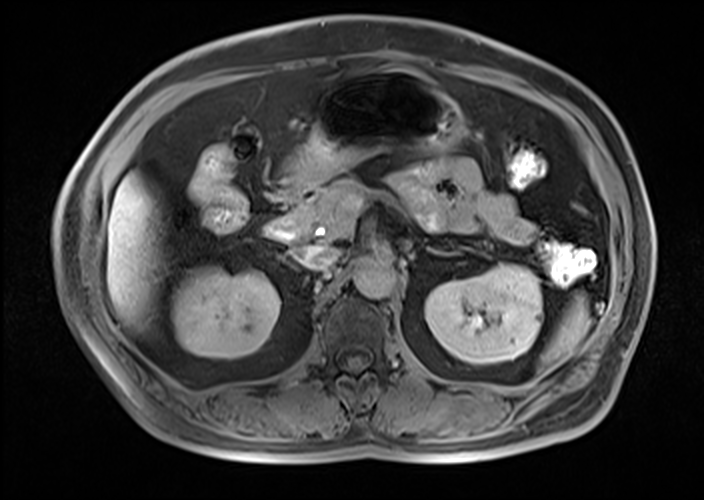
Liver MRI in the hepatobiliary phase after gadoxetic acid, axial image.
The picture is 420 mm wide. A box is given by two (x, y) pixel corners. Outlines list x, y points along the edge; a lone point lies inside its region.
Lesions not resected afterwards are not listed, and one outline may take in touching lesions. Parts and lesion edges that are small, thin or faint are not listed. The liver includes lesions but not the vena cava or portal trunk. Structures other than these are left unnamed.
The liver is seen at outline (128, 176) (137, 180) (149, 202) (145, 241) (133, 254) (139, 268) (141, 299) (131, 313) (118, 309) (108, 291) (108, 224) (112, 204). Spleen: outline (578, 298) (583, 302) (583, 307) (585, 308) (583, 331) (579, 334) (577, 341) (571, 346) (571, 349) (568, 349) (561, 355) (544, 359) (544, 354) (548, 346) (554, 341) (558, 330) (568, 323) (570, 314) (574, 313). The right paraspinal musculature lies at outline (294, 386) (321, 386) (328, 396) (340, 386) (351, 390) (355, 403) (341, 406) (345, 425) (331, 437) (319, 433) (258, 437) (238, 433) (212, 413) (212, 404) (226, 396) (263, 400). The left paraspinal musculature is seen at outline (402, 378) (415, 378) (436, 394) (485, 394) (505, 404) (507, 411) (493, 427) (463, 437) (442, 437) (435, 433) (394, 435) (374, 425) (374, 408) (364, 403) (364, 394) (372, 386) (385, 390).
No lesion that was later resected is cut by this slice.